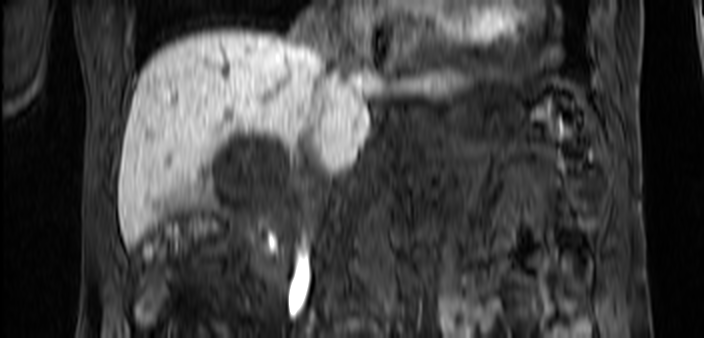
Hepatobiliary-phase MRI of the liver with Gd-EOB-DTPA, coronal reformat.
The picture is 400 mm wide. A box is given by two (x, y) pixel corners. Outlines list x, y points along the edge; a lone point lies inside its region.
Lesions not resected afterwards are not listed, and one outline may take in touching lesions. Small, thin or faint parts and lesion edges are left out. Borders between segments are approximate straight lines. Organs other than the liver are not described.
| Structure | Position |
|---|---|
| Couinaud segment I | outline (333, 74) (340, 74) (361, 96) (369, 130) (349, 167) (341, 168) (336, 179) (329, 179) (330, 170) (318, 162) (312, 138) (296, 136) (296, 128) (310, 101) |
| Couinaud segment II | outline (351, 74) (372, 74) (373, 77) (378, 79) (379, 83) (383, 85) (381, 93) (365, 94) (363, 99) (362, 96) (357, 94) (352, 88) (352, 85) (348, 83) and outline (419, 74) (464, 74) (467, 83) (450, 94) (425, 94) (422, 89) (394, 88) (394, 85) (402, 85) (405, 79) (416, 79) |
| Couinaud segment V | outline (126, 132) (295, 132) (291, 199) (274, 210) (259, 210) (256, 216) (229, 216) (218, 205) (161, 210) (154, 221) (145, 223) (133, 246) (127, 247) (118, 204) |
| Couinaud segment VIII | outline (217, 26) (264, 32) (315, 54) (313, 94) (295, 131) (126, 131) (138, 80) (154, 54) (191, 32) (214, 32) |
| focal liver lesion | outline (235, 127) (244, 127) (247, 132) (272, 132) (281, 138) (287, 149) (289, 172) (279, 204) (272, 210) (259, 210) (256, 216) (229, 216) (226, 210) (220, 209) (212, 194) (212, 159); lying in Couinaud segment V; 54 mm across on this slice; hypointense to the surrounding liver |